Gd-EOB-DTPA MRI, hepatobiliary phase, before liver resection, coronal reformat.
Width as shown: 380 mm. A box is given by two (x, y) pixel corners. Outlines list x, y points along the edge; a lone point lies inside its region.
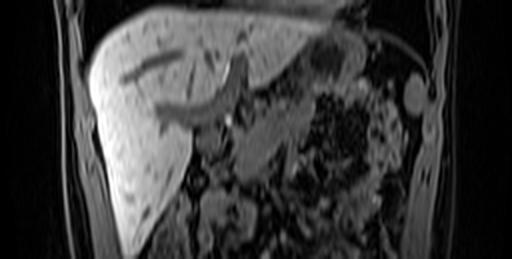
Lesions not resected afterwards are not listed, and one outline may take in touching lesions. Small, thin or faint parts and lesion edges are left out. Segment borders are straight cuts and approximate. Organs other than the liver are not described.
S2 lies at (266, 36). S3 lies at (261, 72). S4: (223, 25). S5 is seen at (147, 151). S8 lies at (159, 60).
No lesion that was later resected is cut by this slice.